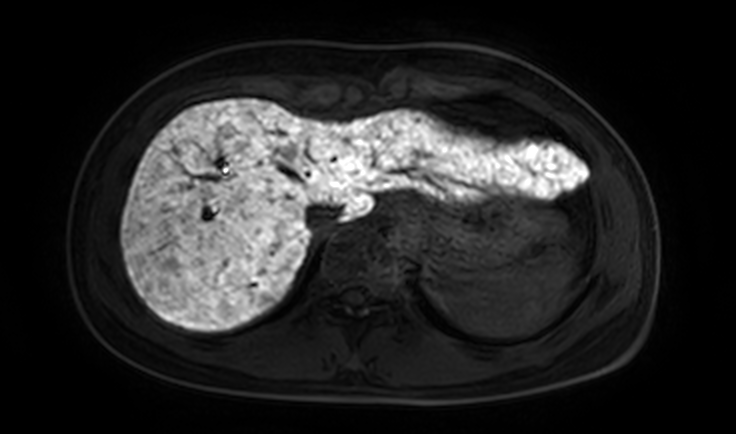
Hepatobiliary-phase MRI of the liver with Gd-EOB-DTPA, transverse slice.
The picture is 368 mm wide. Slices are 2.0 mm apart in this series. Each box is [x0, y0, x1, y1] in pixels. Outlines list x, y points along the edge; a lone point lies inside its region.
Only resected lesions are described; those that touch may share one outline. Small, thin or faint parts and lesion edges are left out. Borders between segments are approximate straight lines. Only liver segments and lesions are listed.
Segment 1 is seen at outline 356,188 369,188 375,194 375,205 363,217 344,217 342,204 336,200 344,190. Segment 2 lies at outline 384,110 423,110 444,128 492,144 531,140 567,146 585,164 585,181 551,199 502,191 456,201 415,187 379,193 356,187 340,193 334,122 371,120. Segment 4 is seen at outline 230,100 267,100 296,116 333,122 339,197 322,201 212,105. Segment 7 lies at outline 304,226 309,226 311,239 287,295 273,307 237,323 217,327 172,323 152,311 130,283 130,272. Segment 8 is seen at outline 208,104 243,132 256,148 319,196 321,203 311,208 309,225 128,273 122,251 122,214 130,201 138,166 154,140 172,122. The liver lesion lies at outline 550,208 567,216 571,229 563,243 542,247 536,241 536,234 530,224 536,214 541,214, longest diameter 21 mm here, hypointense to the surrounding liver.